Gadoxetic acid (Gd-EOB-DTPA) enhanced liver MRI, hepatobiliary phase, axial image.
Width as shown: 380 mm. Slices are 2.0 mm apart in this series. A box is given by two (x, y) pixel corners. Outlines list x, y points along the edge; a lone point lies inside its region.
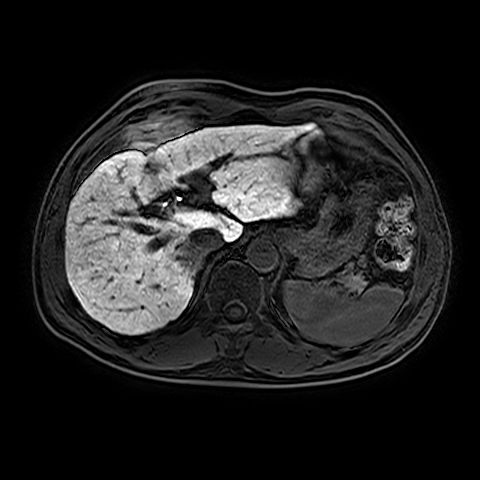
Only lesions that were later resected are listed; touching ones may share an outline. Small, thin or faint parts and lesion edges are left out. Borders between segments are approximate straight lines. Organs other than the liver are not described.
Segment 1 is seen at (192, 211)-(242, 241). Segment 3 is seen at (194, 125)-(311, 221). Segment 4 is seen at outline (191, 134) (194, 135) (200, 167) (179, 176) (173, 184) (163, 183) (158, 178) (157, 169) (152, 163) (147, 162) (143, 170) (124, 154) (137, 152) (146, 156) (169, 142). Segment 5 lies at outline (123, 154) (144, 172) (154, 186) (150, 197) (137, 207) (138, 215) (141, 218) (162, 219) (169, 222) (177, 213) (188, 212) (192, 213) (192, 227) (183, 235) (66, 256) (68, 217) (74, 198) (83, 184) (103, 163). Segment 6 lies at (66, 235)-(204, 334). Hepatic lesion: (171, 241)-(203, 270), lying in segment 6, measuring 27 mm on this slice, darker than the surrounding parenchyma.